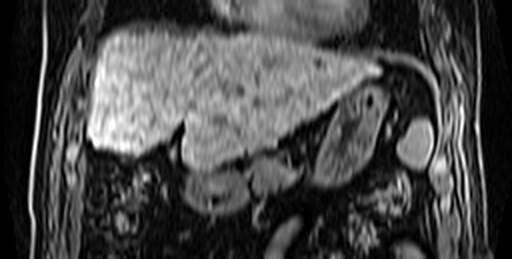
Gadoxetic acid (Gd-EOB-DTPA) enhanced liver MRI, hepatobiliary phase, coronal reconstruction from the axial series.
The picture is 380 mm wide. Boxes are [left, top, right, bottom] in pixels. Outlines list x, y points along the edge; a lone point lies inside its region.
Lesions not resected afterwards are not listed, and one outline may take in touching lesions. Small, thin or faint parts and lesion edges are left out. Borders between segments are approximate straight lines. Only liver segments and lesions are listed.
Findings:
- S2: outline 197,32 212,32 214,36 270,32 272,36 288,36 290,40 310,40 317,49 345,53 347,57 365,57 377,71 344,92 186,92 192,75
- S3: outline 185,93 339,95 315,116 299,120 288,133 278,137 274,145 244,149 212,169 193,169 182,156 186,122 181,120 178,124
- S4: outline 115,32 132,36 141,32 166,32 168,36 195,33 191,75 179,120 164,141 142,153 105,149 95,145 88,132 100,53